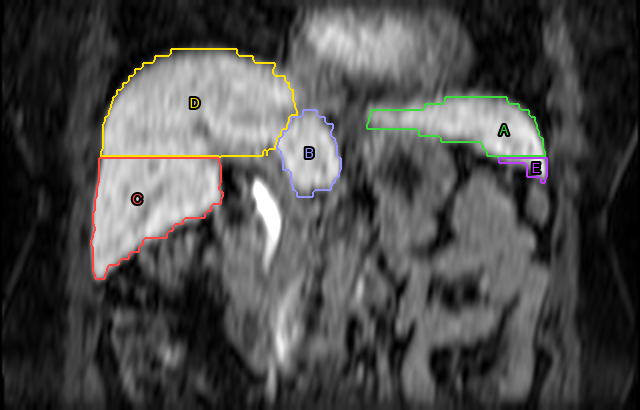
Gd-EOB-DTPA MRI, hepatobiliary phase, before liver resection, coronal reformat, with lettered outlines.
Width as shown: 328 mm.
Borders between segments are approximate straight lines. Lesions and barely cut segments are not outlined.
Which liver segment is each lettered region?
A: Couinaud segment II
B: Couinaud segment I
C: Couinaud segment V
D: Couinaud segment VIII
E: Couinaud segment III